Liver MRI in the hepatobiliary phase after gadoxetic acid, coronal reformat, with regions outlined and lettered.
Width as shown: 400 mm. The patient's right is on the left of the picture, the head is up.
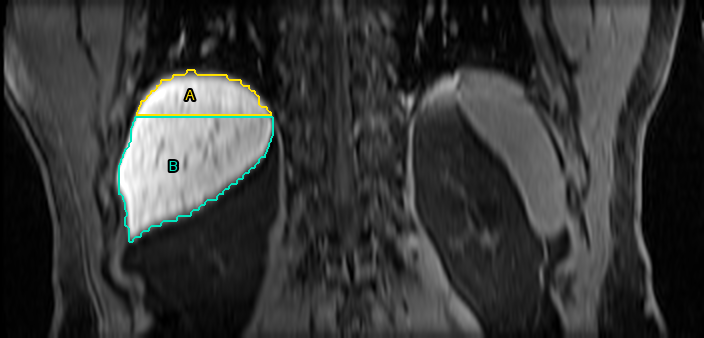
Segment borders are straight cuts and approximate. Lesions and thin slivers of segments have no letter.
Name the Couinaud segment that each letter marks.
A: Couinaud segment VII
B: Couinaud segment VI